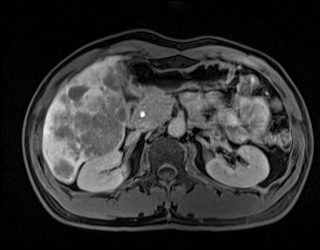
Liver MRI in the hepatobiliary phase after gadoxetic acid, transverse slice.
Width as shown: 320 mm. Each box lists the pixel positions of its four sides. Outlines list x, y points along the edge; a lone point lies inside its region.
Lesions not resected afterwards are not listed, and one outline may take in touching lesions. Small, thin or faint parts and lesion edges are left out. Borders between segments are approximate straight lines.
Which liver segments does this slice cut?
Segments 5 and 6.
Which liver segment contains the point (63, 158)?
Segment 6.
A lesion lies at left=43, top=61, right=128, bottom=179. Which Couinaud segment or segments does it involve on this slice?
Segment 5 with extension into segment 6.
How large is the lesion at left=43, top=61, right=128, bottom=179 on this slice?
About 132 mm.
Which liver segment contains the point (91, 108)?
Segment 5.